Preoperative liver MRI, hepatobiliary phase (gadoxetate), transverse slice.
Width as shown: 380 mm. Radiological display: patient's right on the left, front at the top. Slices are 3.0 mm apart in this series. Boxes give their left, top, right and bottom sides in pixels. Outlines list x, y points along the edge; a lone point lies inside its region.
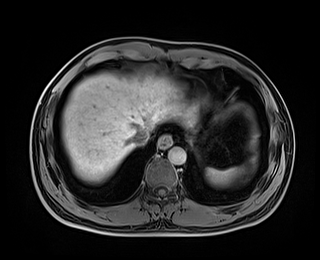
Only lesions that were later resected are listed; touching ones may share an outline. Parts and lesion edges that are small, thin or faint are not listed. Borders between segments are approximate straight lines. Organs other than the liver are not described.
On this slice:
- Segment II: outline (148, 76) (167, 79) (176, 89) (176, 102) (184, 107) (195, 107) (196, 116) (193, 124) (186, 125) (175, 117) (160, 120) (152, 125) (145, 124) (141, 79)
- Segment IV: outline (102, 73) (109, 73) (117, 77) (135, 77) (140, 80) (144, 118) (143, 125) (137, 127) (133, 126) (77, 86) (86, 78)
- Segment VII: outline (125, 142) (131, 143) (133, 147) (103, 179) (98, 181) (87, 180) (82, 178) (75, 171) (71, 159) (72, 157)
- Segment VIII: outline (76, 87) (135, 128) (135, 132) (128, 139) (128, 141) (71, 157) (70, 156) (63, 138) (63, 116) (68, 100)
No lesion that was later resected is cut by this slice.